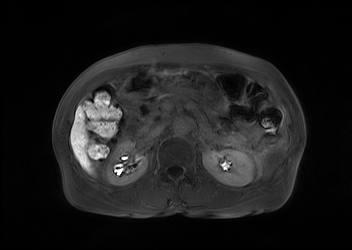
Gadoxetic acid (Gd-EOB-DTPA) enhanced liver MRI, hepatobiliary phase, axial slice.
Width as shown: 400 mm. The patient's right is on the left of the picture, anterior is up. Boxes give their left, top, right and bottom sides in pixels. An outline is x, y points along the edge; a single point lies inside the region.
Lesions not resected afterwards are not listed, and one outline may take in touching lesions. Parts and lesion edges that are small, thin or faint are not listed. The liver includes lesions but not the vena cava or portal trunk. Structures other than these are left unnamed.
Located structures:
- Liver: outline (79, 106) (81, 107) (84, 113) (87, 136) (87, 142) (84, 146) (84, 149) (91, 163) (91, 173) (88, 173) (81, 166) (71, 144) (71, 130) (76, 109)
- Right back muscle group (paraspinal): (153, 194)
- Left back muscle group (paraspinal): (200, 193)